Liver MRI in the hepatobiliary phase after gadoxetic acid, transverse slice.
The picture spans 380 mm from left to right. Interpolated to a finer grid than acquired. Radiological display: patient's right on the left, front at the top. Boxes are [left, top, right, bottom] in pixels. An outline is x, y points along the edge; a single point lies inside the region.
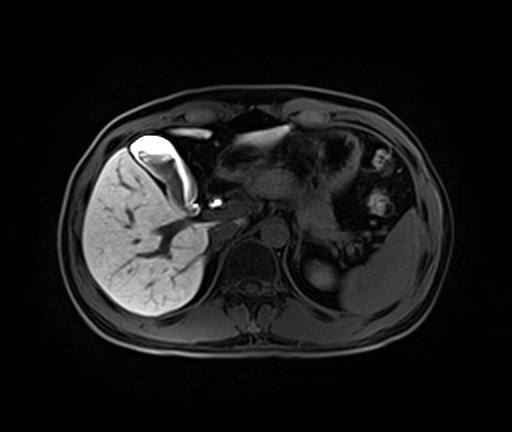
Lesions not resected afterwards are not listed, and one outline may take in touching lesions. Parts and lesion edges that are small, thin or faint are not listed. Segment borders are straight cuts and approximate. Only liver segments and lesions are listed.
Couinaud segment III occupies outline 284,124 291,124 289,131 285,135 278,137 273,142 273,145 267,149 262,149 255,143 236,143 234,141 234,138 242,132 267,130 272,126 283,126. Couinaud segment IV is seen at [168, 128, 209, 137]. Couinaud segment V is seen at [84, 144, 183, 235] and [172, 222, 217, 237]. Couinaud segment VI: [84, 232, 207, 315].
No lesion that was later resected is cut by this slice.